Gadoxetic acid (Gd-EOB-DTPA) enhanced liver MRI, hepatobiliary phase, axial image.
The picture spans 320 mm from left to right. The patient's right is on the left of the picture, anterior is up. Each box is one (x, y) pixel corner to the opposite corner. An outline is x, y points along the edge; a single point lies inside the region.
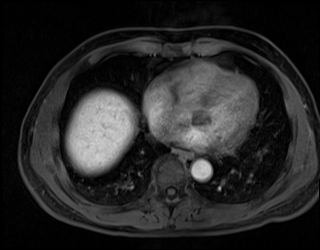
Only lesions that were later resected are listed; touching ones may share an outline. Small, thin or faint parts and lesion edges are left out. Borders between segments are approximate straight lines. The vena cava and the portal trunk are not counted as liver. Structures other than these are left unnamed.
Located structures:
- Liver: (66, 92) to (133, 170)
No lesion that was later resected is cut by this slice.